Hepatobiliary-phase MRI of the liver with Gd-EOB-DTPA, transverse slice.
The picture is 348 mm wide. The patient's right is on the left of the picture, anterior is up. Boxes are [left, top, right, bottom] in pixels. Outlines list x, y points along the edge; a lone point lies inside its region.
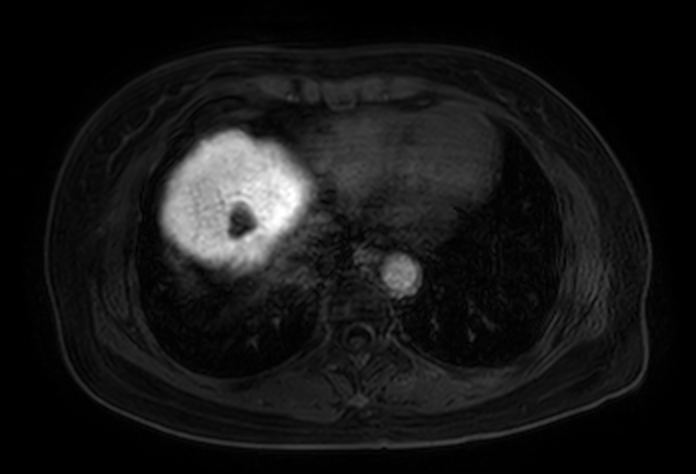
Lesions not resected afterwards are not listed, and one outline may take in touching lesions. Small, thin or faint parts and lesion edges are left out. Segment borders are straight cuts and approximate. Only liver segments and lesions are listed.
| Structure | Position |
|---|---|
| S4 | outline 226,132 239,132 254,142 277,146 301,176 305,186 303,201 285,225 168,191 170,182 202,144 |
| S7 | outline 190,246 194,248 219,248 220,250 261,250 261,255 249,267 238,269 237,267 232,267 229,263 204,257 |
| S8 | outline 168,192 181,194 283,227 261,249 220,249 219,247 186,245 172,235 164,225 164,204 |
| hepatic lesion | [228, 202, 257, 239]; located in S8 with extension into S4; 20 mm across on this slice; hypointense to the surrounding liver |